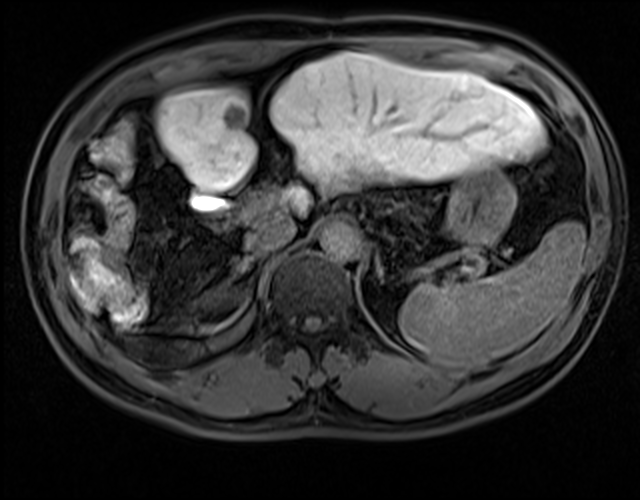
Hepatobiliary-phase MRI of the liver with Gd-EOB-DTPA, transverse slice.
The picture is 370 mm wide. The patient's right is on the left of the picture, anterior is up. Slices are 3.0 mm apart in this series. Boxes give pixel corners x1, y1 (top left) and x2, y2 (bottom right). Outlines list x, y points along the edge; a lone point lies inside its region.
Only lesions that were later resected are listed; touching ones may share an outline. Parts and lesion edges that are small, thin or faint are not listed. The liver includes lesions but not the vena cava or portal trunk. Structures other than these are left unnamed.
The liver lies at outline 202,90 237,90 247,102 249,119 243,126 243,133 251,138 255,157 251,167 227,187 202,187 192,181 162,135 164,102 174,96 and outline 346,52 375,56 420,72 459,72 477,76 509,92 533,112 541,132 539,143 533,149 511,157 492,157 481,165 431,179 356,173 339,181 320,181 300,167 296,146 274,125 272,100 300,68 and outline 290,186 301,186 302,188 305,188 311,196 311,201 303,213 300,213 292,205 292,202 288,201 284,197 286,190. The spleen occupies outline 564,224 579,228 579,261 571,285 557,307 527,335 522,335 505,349 477,357 444,357 410,337 402,320 404,310 418,288 485,284 509,276 538,251 538,246 554,228. The focal liver lesion lies at outline 232,100 239,102 245,108 249,119 241,129 228,133 220,116 222,115 222,108, longest diameter 19 mm here, darker than the surrounding parenchyma.